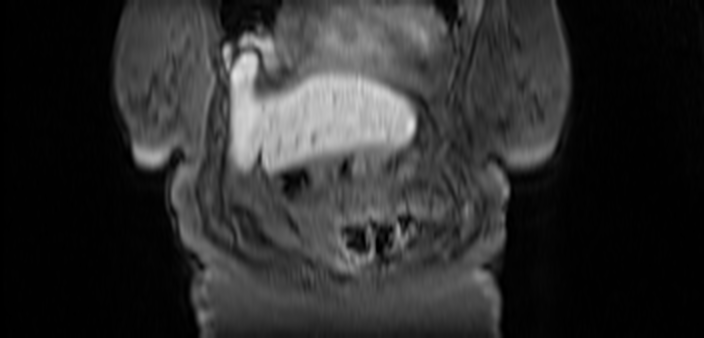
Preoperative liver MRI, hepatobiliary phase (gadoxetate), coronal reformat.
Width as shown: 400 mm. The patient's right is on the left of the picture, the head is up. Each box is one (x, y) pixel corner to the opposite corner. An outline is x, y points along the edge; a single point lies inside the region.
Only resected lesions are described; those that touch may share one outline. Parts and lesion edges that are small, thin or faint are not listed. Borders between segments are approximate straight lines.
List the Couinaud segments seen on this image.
Segments II, III and IV.
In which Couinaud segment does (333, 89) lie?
Segment II.
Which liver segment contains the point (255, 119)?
Segment IV.